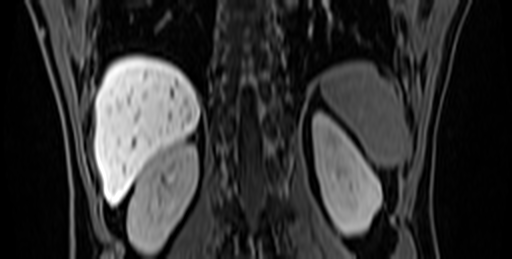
Hepatobiliary-phase MRI of the liver with Gd-EOB-DTPA, coronal reformat.
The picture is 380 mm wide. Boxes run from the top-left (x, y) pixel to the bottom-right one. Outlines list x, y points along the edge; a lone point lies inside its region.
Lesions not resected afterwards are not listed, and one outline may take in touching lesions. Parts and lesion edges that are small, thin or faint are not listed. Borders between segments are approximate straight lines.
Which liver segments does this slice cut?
Couinaud segments VI and VII.
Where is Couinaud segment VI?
Outline 96,105 198,105 199,116 195,128 188,137 176,141 174,145 168,145 166,149 160,149 143,163 129,189 115,205 112,205 104,193 104,183 94,148.
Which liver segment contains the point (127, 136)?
Couinaud segment VI.
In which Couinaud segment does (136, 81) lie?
Couinaud segment VII.
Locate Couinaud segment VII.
Outline 126,57 149,57 151,61 165,61 167,65 173,65 189,82 197,104 96,104 108,69 116,61 124,61.